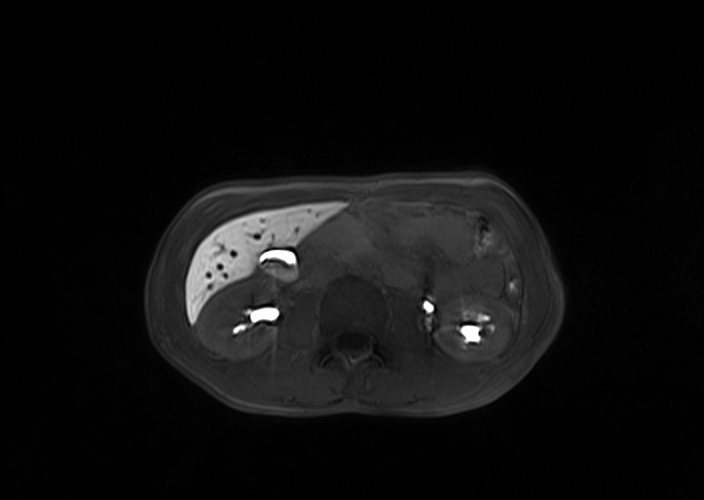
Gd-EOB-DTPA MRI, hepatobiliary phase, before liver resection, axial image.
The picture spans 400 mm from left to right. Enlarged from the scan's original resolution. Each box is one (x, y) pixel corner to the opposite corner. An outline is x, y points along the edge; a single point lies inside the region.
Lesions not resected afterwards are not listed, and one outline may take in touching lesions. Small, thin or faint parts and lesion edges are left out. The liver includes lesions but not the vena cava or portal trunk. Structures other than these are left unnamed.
On this slice:
- Liver: outline 308,202 345,202 347,207 322,221 295,243 262,251 255,260 255,271 245,279 218,289 203,304 192,325 186,315 186,280 202,242 228,220
- Right paraspinal muscle group: (287, 378)
- Left paraspinal muscle group: (416, 379)